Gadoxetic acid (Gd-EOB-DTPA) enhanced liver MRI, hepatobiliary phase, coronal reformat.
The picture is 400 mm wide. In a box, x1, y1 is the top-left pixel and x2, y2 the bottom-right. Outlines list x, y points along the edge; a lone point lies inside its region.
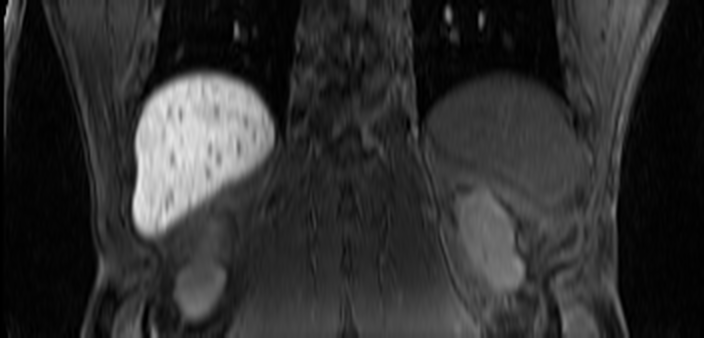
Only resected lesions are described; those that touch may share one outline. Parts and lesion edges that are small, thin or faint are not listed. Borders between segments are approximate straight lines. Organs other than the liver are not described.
Segment VI: outline 138,169 249,169 249,172 241,173 238,179 232,179 215,194 207,194 166,231 155,231 152,237 145,237 134,225 132,215. Segment VII is seen at outline 185,74 226,74 229,79 240,79 261,101 273,122 273,146 269,149 269,157 258,168 138,168 136,128 142,107 162,85 168,85 171,79 182,79.